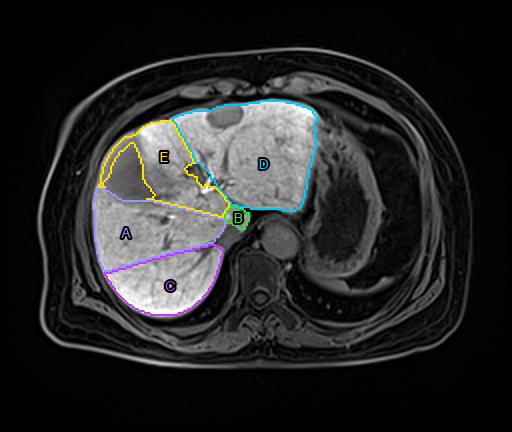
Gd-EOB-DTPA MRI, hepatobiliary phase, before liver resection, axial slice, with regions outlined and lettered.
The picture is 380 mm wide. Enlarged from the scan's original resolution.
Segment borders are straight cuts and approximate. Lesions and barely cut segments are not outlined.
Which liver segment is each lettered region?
A: segment VIII
B: segment I
C: segment VII
D: segment II
E: segment IV